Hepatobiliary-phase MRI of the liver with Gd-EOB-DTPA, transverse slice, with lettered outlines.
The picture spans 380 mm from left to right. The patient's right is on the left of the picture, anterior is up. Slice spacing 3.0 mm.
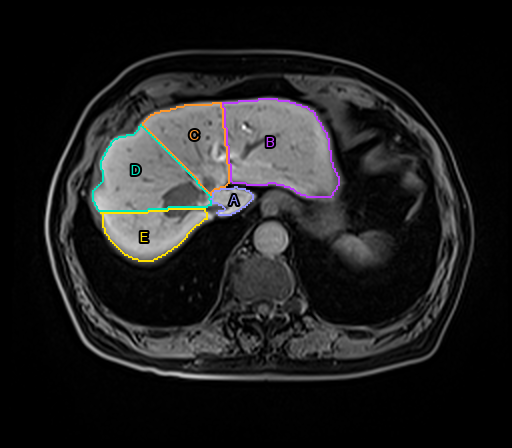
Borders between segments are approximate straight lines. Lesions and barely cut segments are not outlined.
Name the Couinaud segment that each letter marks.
A: segment I
B: segment II
C: segment IV
D: segment VIII
E: segment VII